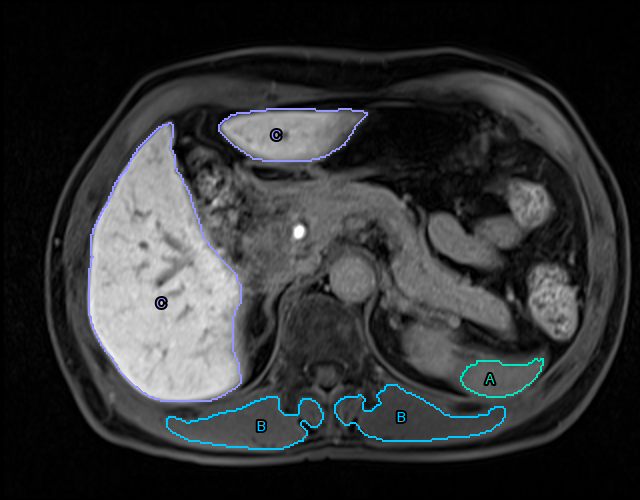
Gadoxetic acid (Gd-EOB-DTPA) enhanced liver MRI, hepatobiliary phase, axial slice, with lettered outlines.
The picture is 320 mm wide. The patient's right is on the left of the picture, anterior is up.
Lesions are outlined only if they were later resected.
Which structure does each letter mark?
A: spleen
B: paraspinal muscle group
C: liver